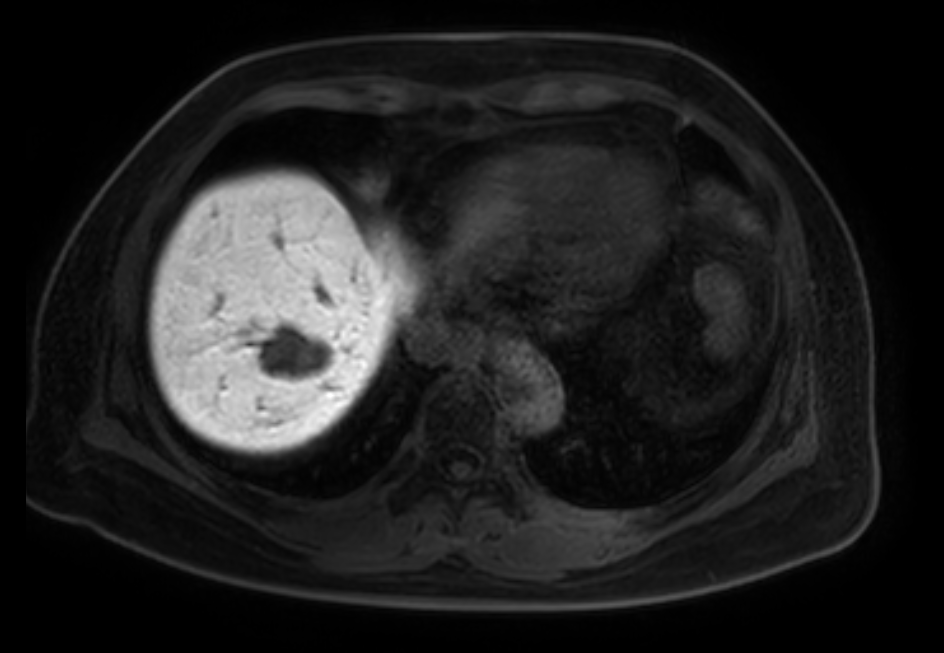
Gd-EOB-DTPA MRI, hepatobiliary phase, before liver resection, transverse slice.
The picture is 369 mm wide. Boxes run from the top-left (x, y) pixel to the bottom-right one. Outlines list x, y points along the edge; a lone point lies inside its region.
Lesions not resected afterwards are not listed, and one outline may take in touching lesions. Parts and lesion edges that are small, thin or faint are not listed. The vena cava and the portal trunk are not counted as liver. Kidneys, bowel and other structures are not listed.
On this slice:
- Liver: outline 269,173 303,176 330,193 365,244 395,266 404,293 389,318 376,364 343,409 301,441 250,449 209,437 174,407 154,359 152,306 163,257 195,202 224,183
- Spleen: outline 716,264 727,265 733,271 743,294 738,306 722,312 710,309 703,302 698,289 702,271
- Liver lesion: outline 284,325 297,326 313,343 328,345 331,350 331,364 313,377 304,380 276,380 265,377 261,369 263,345 279,327; longest diameter 29 mm here; hypointense relative to the liver